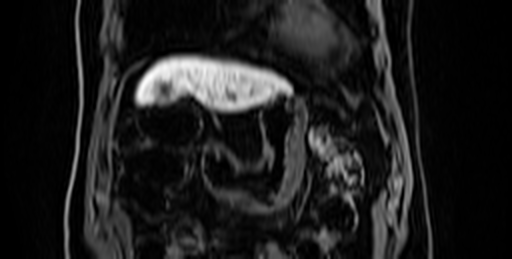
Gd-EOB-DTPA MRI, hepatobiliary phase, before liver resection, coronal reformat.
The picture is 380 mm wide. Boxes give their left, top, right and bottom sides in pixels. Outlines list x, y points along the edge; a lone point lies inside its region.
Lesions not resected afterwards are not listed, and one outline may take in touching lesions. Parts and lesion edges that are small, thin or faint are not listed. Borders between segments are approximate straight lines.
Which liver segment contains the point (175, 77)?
Segment IV (left medial section).
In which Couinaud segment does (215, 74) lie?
Segment II (left lateral section, superior).
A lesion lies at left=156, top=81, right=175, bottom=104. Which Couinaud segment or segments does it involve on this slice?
Segment IV.
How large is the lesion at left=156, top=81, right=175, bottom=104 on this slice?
About 20 mm.
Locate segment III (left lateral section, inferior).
Outline (198, 89) (289, 89) (289, 91) (279, 92) (276, 96) (269, 96) (261, 104) (251, 104) (249, 108) (235, 108) (233, 112) (224, 112) (222, 108) (212, 108) (210, 104) (202, 104) (196, 96).
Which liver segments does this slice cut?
Segments II, III and IV.